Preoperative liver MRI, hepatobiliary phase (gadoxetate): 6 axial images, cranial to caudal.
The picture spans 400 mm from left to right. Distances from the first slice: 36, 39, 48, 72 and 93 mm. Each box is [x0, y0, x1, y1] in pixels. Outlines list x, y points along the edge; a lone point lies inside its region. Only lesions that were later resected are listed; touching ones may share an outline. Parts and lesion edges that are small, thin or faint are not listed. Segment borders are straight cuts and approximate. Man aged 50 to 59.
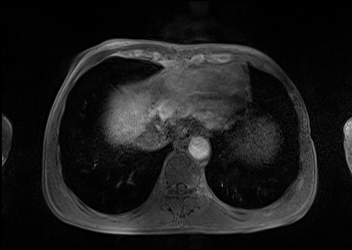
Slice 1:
Cuts segments II, IV and VIII.
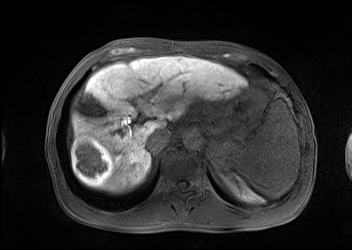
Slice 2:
Cuts segments I, III, IV, VII and VIII. Liver lesion at [71, 133, 112, 186], in segments VII and VIII, 64 mm across on this slice.
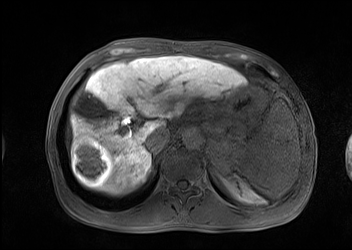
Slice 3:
Cuts segments I, III, IV, VII and VIII. Liver lesion at [70, 133, 112, 187], lying in segments VII and VIII, 64 mm across on this slice.
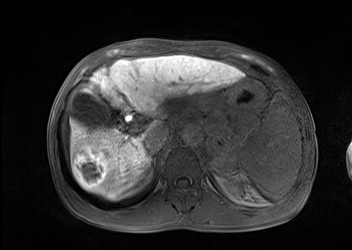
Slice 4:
Cuts segments III, IV, V and VI. Liver lesion at [72, 145, 106, 188], lying in segment VI, extending into segment V, longest diameter 52 mm here.
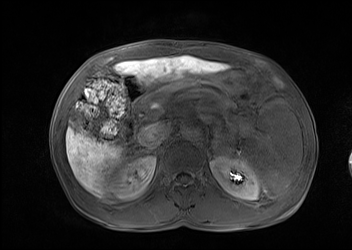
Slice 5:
Cuts segments III, V and VI.
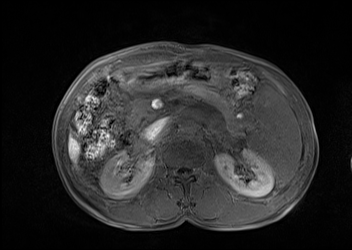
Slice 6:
Cuts the liver.
Impression: liver lesion in segments VI, VII and VIII, up to 64 mm across; later resected. Pathology result on record: hepatocellular carcinoma. Pathology of the surrounding liver: fibrosis or cirrhosis.